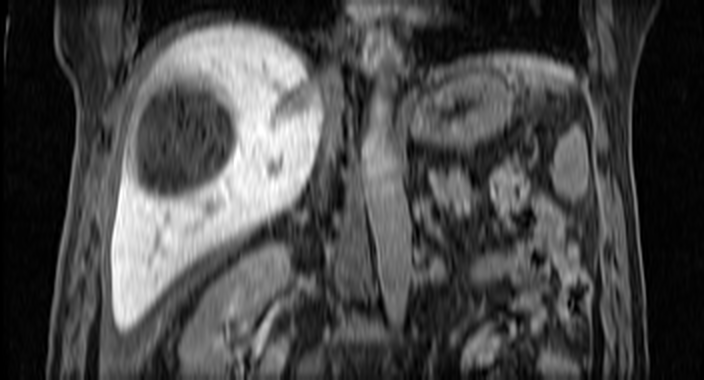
Hepatobiliary-phase MRI of the liver with Gd-EOB-DTPA, coronal reformat.
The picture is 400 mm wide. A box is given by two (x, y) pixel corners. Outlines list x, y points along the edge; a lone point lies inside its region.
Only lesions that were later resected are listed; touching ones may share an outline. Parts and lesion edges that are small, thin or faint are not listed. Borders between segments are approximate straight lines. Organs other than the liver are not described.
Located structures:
- Segment VI: (172, 207)
- Segment VII: (220, 89)
- Focal liver lesion: (132, 69)-(239, 205); located in segment VII with extension into segment VI; measuring 85 mm on this slice; darker than the surrounding parenchyma